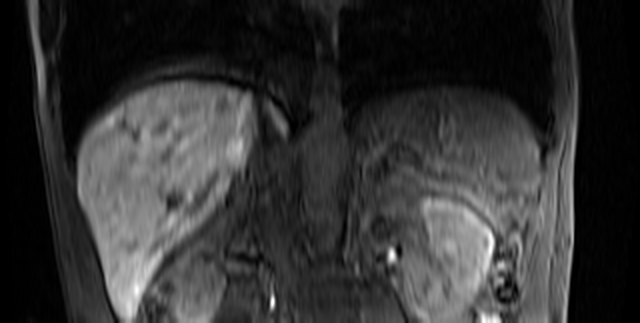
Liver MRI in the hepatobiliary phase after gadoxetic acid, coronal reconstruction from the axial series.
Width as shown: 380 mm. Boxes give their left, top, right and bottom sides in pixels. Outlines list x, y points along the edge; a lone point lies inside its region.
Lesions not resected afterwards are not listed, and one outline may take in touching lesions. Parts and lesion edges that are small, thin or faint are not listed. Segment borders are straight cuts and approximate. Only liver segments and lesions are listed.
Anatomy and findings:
- S6: (138, 213)
- S7: (179, 123)
No lesion that was later resected is cut by this slice.